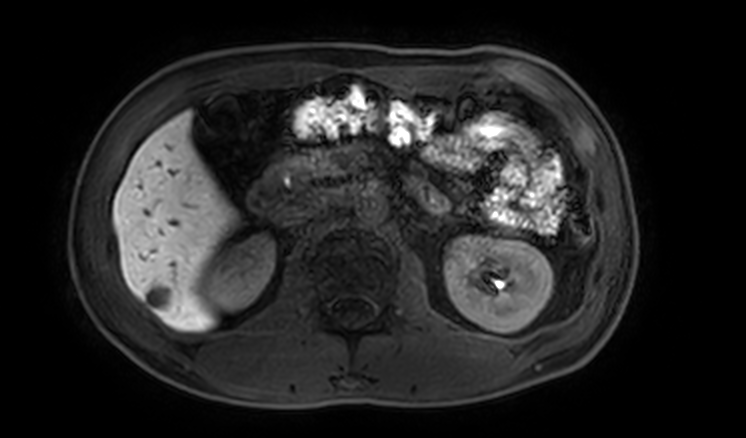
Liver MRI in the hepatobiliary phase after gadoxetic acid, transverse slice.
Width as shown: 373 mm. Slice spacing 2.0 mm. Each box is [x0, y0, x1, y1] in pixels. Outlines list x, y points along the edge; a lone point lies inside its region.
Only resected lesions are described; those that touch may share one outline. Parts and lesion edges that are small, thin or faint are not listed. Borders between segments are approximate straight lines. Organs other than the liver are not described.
Segment V: (169, 212). Segment VI: (164, 289). The focal liver lesion occupies [146, 284, 171, 309], located in segment VI, longest diameter 14 mm here, hypointense to the surrounding liver.